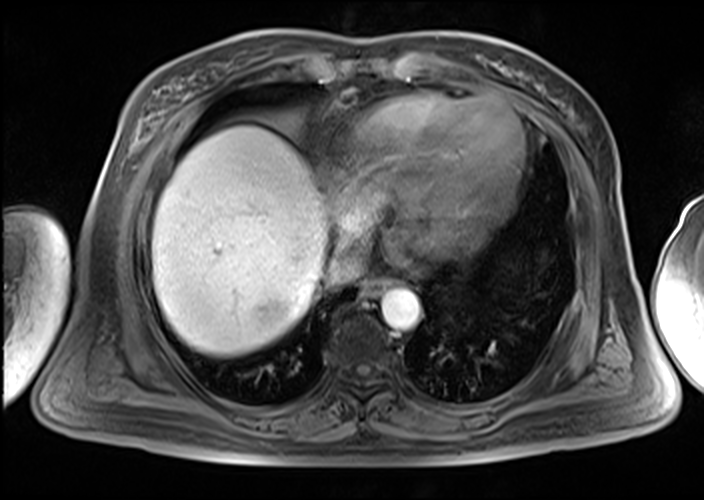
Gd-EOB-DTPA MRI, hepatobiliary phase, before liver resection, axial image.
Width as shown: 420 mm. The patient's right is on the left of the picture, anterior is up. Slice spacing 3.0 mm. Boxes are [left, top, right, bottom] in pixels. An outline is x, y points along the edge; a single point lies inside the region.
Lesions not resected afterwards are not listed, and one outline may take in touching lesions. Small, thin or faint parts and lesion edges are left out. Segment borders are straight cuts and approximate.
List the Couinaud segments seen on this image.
S4, S7 and S8.
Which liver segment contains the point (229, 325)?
S7.
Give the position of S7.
Outline 294,290 309,291 303,307 285,327 279,333 239,351 216,351 192,343 164,311 164,306 219,302.